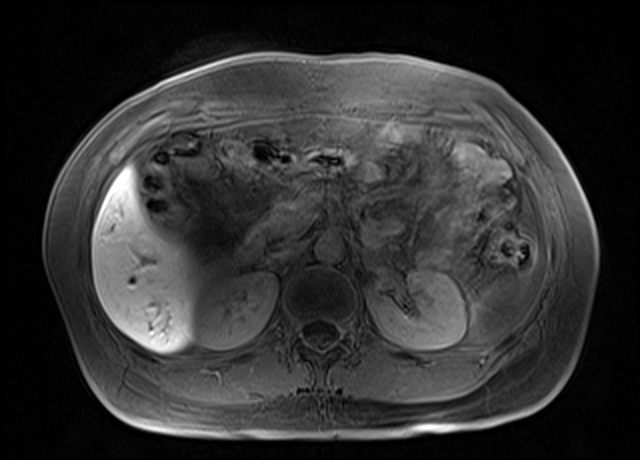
Gd-EOB-DTPA MRI, hepatobiliary phase, before liver resection, axial image.
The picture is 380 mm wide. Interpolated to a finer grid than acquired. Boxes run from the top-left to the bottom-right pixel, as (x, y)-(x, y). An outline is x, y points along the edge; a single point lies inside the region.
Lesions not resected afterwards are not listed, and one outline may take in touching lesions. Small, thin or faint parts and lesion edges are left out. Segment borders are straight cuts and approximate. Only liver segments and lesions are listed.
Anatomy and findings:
- S5: outline (126, 170) (131, 172) (135, 199) (145, 221) (166, 242) (173, 244) (181, 252) (181, 257) (92, 267) (92, 236) (98, 214) (112, 186)
- S6: (94, 258)-(193, 351)
No resected lesion lies on this slice.